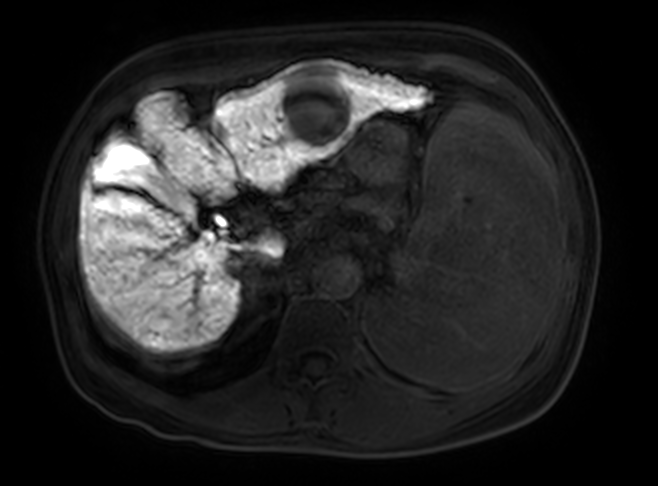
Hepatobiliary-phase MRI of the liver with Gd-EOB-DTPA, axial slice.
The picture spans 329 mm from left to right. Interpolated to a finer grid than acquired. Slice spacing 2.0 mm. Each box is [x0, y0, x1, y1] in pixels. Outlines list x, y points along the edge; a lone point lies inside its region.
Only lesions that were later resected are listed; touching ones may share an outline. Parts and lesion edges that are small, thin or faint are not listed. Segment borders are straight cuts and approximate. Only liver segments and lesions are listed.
Segment I (caudate lobe) occupies outline 268,232 275,234 283,242 283,249 281,250 281,255 277,259 272,259 271,257 268,257 258,247 258,238 265,236. Segment III (left lateral section, inferior) is seen at outline 298,60 347,60 380,76 389,74 425,88 435,99 415,109 370,113 343,149 323,161 302,165 285,187 262,189 252,185 230,159 214,129 212,112 224,94 249,92. Segment IV (left medial section) lies at outline 152,92 179,98 189,108 193,121 227,152 241,174 233,201 218,203 204,197 186,185 163,157 146,151 132,108 144,94. Segment V (right anterior section, inferior) occupies outline 108,188 115,188 120,194 141,194 144,200 171,210 175,219 196,236 207,234 216,242 257,245 249,253 224,253 209,259 84,279 82,204 101,196. Segment VI (right posterior section, inferior) occupies outline 220,256 225,256 225,267 237,282 239,301 227,329 215,339 177,349 146,345 135,335 110,325 88,295 86,280. The lesion occupies outline 308,62 331,64 347,96 349,121 325,143 304,141 286,115 286,82, in segment III, measuring 42 mm on this slice, darker than the surrounding parenchyma.